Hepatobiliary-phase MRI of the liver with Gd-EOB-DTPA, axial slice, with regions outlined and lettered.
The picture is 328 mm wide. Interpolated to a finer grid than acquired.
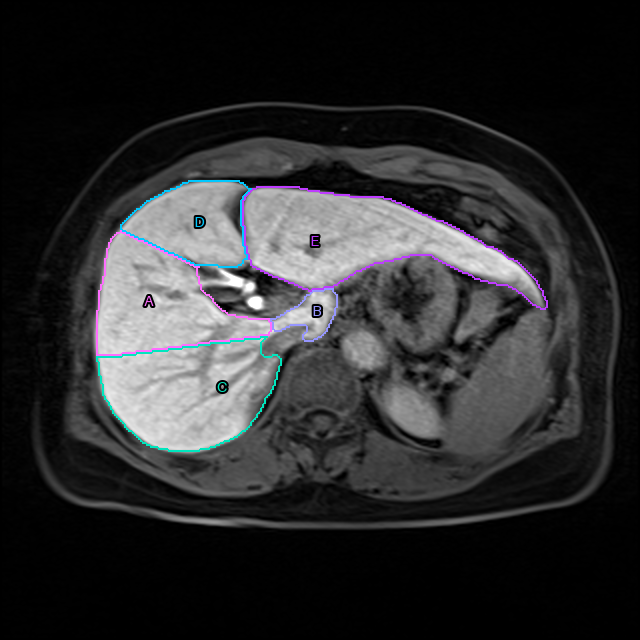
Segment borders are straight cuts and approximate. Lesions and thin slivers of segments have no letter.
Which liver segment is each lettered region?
A: segment V (right anterior section, inferior)
B: segment I (caudate lobe)
C: segment VI (right posterior section, inferior)
D: segment IV (left medial section)
E: segment III (left lateral section, inferior)